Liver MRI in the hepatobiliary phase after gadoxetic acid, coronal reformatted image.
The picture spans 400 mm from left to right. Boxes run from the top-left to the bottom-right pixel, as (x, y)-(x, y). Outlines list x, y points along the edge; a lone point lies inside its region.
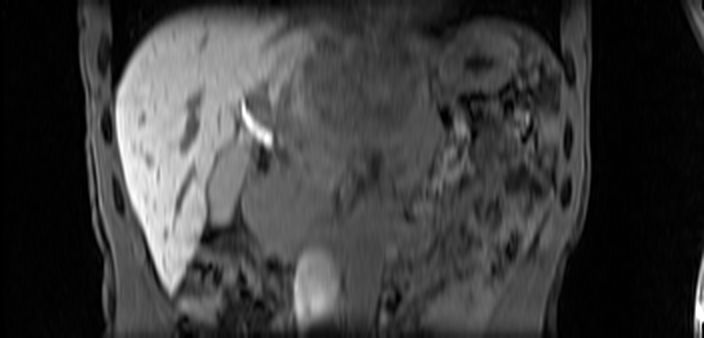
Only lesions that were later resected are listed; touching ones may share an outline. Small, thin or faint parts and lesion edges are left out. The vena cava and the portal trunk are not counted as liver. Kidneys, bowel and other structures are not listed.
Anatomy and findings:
- Liver: outline (191, 5) (261, 11) (284, 26) (300, 26) (311, 37) (315, 32) (406, 32) (415, 38) (429, 75) (431, 104) (417, 112) (419, 120) (407, 120) (402, 131) (355, 131) (344, 142) (302, 120) (241, 120) (247, 135) (231, 136) (213, 154) (203, 191) (205, 225) (185, 278) (169, 295) (132, 209) (114, 112) (118, 80) (136, 48) (161, 21)
- Liver lesion: outline (315, 37) (410, 42) (425, 70) (421, 88) (429, 96) (417, 101) (417, 120) (399, 120) (402, 131) (321, 131) (316, 117) (302, 109) (308, 104) (306, 96) (298, 93) (304, 83) (306, 48) (314, 46); longest diameter 75 mm here; hypointense to the surrounding liver